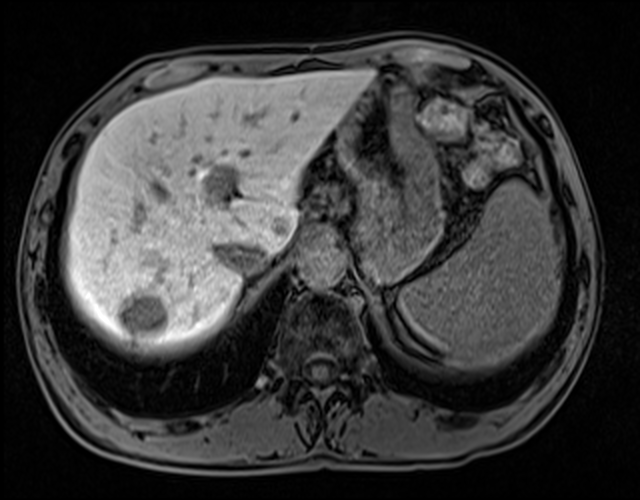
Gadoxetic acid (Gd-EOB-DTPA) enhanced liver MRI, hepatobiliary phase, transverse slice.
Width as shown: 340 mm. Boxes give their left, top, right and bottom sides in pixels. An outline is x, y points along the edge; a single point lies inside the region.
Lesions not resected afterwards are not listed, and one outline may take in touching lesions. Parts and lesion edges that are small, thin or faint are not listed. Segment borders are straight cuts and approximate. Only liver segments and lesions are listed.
S1 is seen at outline (236, 198) (275, 200) (276, 202) (291, 204) (297, 210) (295, 233) (275, 253) (268, 253) (257, 245) (224, 241) (220, 227) (220, 214). S2: outline (370, 68) (375, 70) (375, 75) (301, 168) (297, 178) (299, 191) (293, 203) (234, 195) (224, 78) (281, 78). S4 occupies outline (208, 78) (223, 78) (229, 167) (235, 196) (219, 217) (100, 135) (108, 122) (128, 106). S7: outline (190, 250) (213, 250) (219, 263) (235, 272) (241, 283) (213, 329) (177, 345) (140, 349) (120, 343) (90, 321) (70, 283) (70, 260). S8 is seen at outline (98, 136) (119, 146) (136, 162) (217, 216) (223, 243) (213, 249) (68, 261) (68, 222) (76, 201) (76, 182) (84, 154). The lesion is seen at outline (140, 288) (147, 288) (150, 294) (165, 300) (169, 323) (149, 345) (134, 347) (128, 336) (118, 329) (116, 312) (120, 304), lying in S7, longest diameter 32 mm here, darker than the surrounding parenchyma.